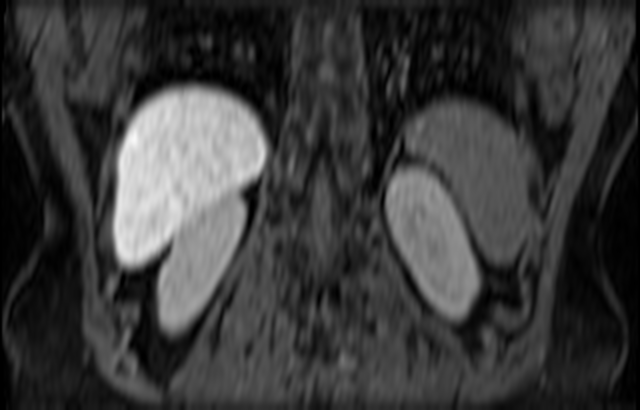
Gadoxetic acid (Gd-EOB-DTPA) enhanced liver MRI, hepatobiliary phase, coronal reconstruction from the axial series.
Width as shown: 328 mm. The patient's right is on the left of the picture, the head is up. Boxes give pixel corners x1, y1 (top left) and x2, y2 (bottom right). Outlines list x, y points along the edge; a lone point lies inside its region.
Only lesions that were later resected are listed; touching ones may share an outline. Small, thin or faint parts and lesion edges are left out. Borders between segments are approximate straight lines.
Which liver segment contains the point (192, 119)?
Segment VII.
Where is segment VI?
Outline 119,157 262,157 263,169 246,190 225,190 218,204 199,204 178,231 169,233 163,251 150,265 135,265 132,272 125,272 112,251 116,240 110,237.
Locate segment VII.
Outline 173,82 214,82 217,89 232,89 235,96 242,96 267,138 267,155 120,156 120,145 128,135 126,124 132,121 140,104 155,89 170,89.
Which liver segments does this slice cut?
Segments VI and VII.
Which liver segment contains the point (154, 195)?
Segment VI.